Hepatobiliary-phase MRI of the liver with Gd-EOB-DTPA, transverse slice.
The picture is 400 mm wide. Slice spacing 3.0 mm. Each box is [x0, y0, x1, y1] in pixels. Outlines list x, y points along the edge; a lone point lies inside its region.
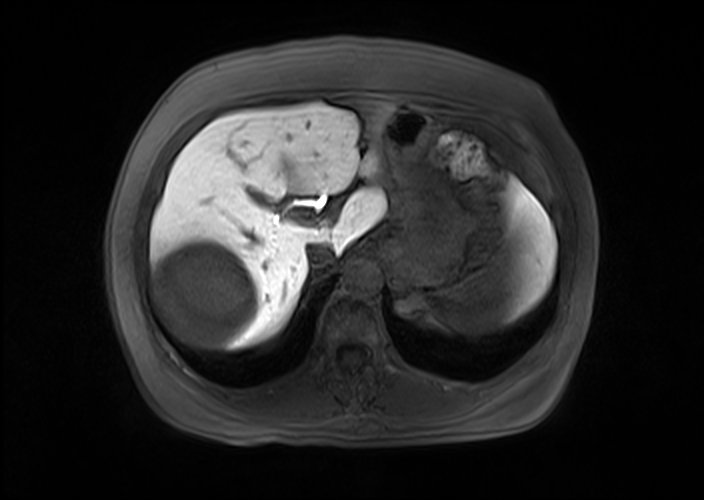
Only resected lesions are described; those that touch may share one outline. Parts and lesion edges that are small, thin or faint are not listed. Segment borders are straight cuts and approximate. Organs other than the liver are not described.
Couinaud segment I: outline 362,188 383,190 387,200 383,217 367,231 352,239 339,255 334,253 325,241 310,241 306,224 335,222 344,202. Couinaud segment III is seen at outline 368,150 375,150 377,154 377,169 369,177 364,177 358,171 358,168 366,157 and outline 510,174 543,204 557,234 557,261 551,287 519,321 508,319 516,297 516,246 510,237 510,214 506,205 506,184. Couinaud segment IV: outline 310,104 343,110 357,118 359,124 357,173 345,189 331,195 296,195 254,115 256,110 287,110. Couinaud segment VII lies at outline 156,204 258,244 261,242 262,246 265,244 303,258 305,275 295,307 275,333 235,349 194,347 180,341 152,313 148,278 150,226. Couinaud segment VIII is seen at outline 236,112 253,112 289,180 287,193 274,201 271,209 284,220 289,218 305,224 309,241 303,246 303,257 265,243 262,245 261,241 258,243 156,203 172,162 194,134 220,116. Lesion: [150, 240, 259, 349], lying in Couinaud segment VII, longest diameter 67 mm here, darker than the surrounding parenchyma.